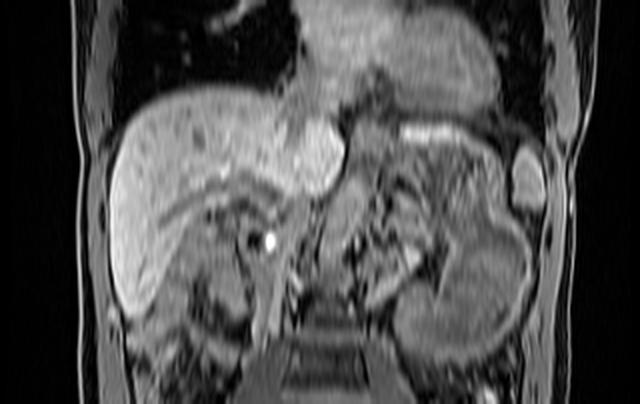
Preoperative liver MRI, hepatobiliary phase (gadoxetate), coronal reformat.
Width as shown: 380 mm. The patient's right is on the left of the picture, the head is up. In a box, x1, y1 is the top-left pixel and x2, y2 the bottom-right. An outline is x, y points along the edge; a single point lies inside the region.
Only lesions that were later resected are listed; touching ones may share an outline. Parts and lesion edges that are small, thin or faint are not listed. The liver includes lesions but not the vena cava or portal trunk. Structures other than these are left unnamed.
{"liver": "outline 193,86 236,86 274,101 289,127 285,145 291,152 307,121 334,121 343,142 343,165 322,196 281,191 272,181 255,181 248,171 241,171 236,181 217,181 217,187 225,188 225,200 197,213 171,253 151,306 142,317 127,317 118,301 110,256 114,157 133,116 and outline 399,121 452,121 467,132 467,140 406,140 404,135 400,135 402,127", "spleen": "outline 518,152 533,152 533,160 541,173 542,206 527,206 516,195 512,183"}
This slice passes through no resected lesion.